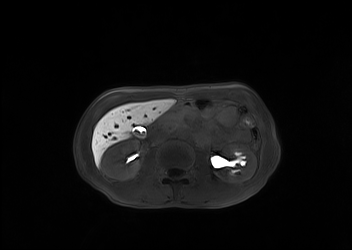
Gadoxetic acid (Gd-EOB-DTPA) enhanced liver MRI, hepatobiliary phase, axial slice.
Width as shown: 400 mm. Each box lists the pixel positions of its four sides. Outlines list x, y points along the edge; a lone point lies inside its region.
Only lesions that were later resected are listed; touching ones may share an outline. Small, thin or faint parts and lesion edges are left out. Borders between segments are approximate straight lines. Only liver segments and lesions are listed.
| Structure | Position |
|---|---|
| segment IV | outline (167, 99) (176, 100) (169, 109) (149, 124) (137, 124) (132, 107) (133, 103) |
| segment V | outline (127, 103) (131, 104) (136, 122) (130, 129) (131, 136) (115, 142) (95, 129) (99, 121) (108, 112) (117, 106) |
| segment VI | outline (95, 130) (101, 135) (113, 141) (113, 142) (112, 142) (102, 153) (98, 167) (97, 167) (95, 164) (95, 158) (93, 156) (93, 150) (92, 149) (92, 140) (93, 139) (93, 135) |
This slice passes through no resected lesion.